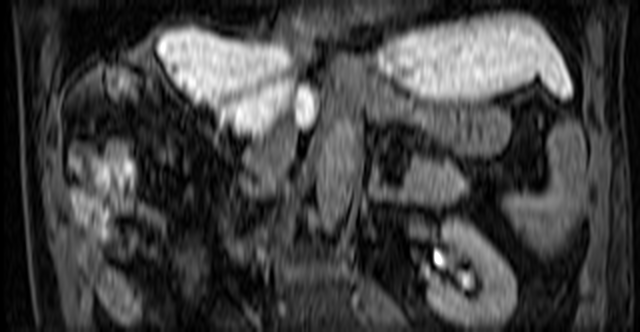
Gd-EOB-DTPA MRI, hepatobiliary phase, before liver resection, coronal reformatted image.
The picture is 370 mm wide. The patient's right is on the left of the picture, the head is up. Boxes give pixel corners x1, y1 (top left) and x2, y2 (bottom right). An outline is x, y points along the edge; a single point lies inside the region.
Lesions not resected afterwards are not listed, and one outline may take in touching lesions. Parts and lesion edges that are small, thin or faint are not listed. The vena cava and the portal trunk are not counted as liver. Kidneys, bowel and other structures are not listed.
Anatomy and findings:
- Liver: outline 185,26 243,47 280,47 287,58 279,73 283,92 310,88 317,94 313,123 299,129 292,110 281,108 271,123 257,129 227,114 223,118 207,98 193,98 158,50 167,31 and outline 468,16 533,16 555,48 571,92 552,92 541,72 516,87 479,92 476,98 467,98 464,92 420,92 405,72 387,72 380,66 382,53 401,36 424,31 427,26 466,21
- Spleen: outline 558,125 575,125 579,131 581,185 575,206 561,219 567,224 559,234 561,242 541,243 532,237 524,221 522,203 548,202 556,195 558,177 550,159 550,141
No resected lesion lies on this slice.